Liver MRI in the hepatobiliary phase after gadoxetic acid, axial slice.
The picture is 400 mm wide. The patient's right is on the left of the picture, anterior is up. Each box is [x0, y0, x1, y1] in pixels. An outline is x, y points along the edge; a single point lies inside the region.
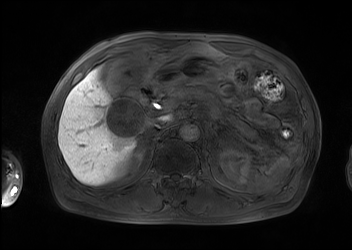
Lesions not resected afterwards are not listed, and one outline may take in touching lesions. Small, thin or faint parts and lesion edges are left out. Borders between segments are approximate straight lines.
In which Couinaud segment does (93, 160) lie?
Couinaud segment VI.
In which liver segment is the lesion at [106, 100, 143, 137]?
Couinaud segment V.
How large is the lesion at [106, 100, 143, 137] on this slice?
About 46 mm.
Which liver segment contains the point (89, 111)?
Couinaud segment V.
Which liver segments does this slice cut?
Couinaud segments V and VI.
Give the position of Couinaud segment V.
[58, 70, 145, 136].
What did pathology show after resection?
Hepatocellular carcinoma.